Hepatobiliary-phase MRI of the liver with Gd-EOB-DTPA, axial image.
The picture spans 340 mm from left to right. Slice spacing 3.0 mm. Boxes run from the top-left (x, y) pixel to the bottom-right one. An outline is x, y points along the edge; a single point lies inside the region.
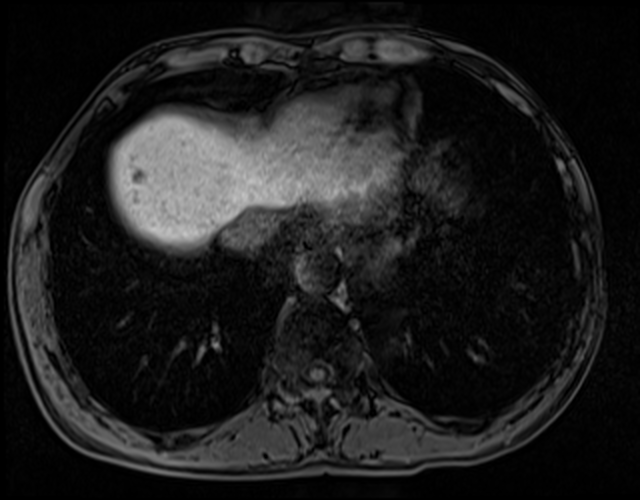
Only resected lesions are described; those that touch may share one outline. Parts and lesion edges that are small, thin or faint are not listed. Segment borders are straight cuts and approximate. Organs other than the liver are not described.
{"segment II": "(297, 163)", "segment IV": "(207, 162)", "segment VIII": "(154, 206)"}
No resected lesion lies on this slice.